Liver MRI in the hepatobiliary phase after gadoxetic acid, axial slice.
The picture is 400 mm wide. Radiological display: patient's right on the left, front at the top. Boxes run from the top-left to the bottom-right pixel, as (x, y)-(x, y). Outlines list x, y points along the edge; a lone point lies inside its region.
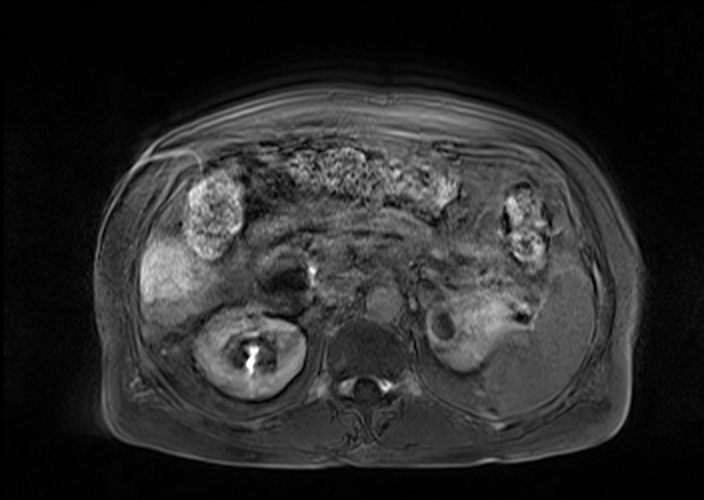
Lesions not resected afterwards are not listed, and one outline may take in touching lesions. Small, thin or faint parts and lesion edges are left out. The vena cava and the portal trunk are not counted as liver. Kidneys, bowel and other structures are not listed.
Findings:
- Liver: outline (158, 240) (171, 240) (203, 260) (217, 274) (211, 287) (195, 295) (178, 295) (173, 299) (154, 297) (146, 301) (140, 289) (140, 272) (148, 250)
- Spleen: outline (562, 258) (577, 266) (587, 311) (591, 312) (591, 327) (579, 348) (575, 369) (561, 385) (541, 397) (513, 405) (502, 403) (496, 391) (498, 372) (542, 321) (556, 289) (556, 268)
- Right paraspinal musculature: (313, 429)
- Left paraspinal musculature: (425, 423)
No resected lesion lies on this slice.